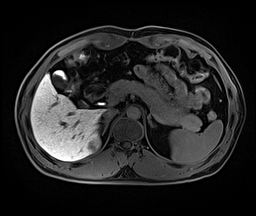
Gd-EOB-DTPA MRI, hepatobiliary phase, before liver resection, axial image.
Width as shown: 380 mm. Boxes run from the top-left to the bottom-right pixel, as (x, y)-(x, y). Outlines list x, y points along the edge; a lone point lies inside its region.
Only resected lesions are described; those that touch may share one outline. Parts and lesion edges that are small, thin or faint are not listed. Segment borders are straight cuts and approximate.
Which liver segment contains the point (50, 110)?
Segment V.
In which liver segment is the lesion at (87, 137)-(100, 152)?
Segment VI.
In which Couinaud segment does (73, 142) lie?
Segment VI.
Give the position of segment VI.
Outline (95, 120) (97, 120) (96, 132) (100, 139) (100, 145) (94, 152) (92, 152) (79, 159) (62, 160) (51, 155) (38, 143) (34, 135) (34, 132) (37, 131).
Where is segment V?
Outline (47, 74) (49, 76) (50, 82) (58, 94) (66, 97) (77, 109) (100, 110) (101, 113) (98, 118) (89, 121) (33, 131) (33, 127) (31, 123) (32, 103) (39, 84) (44, 76).
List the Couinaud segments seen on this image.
Segments V and VI.
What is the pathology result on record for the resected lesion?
Hepatocellular carcinoma.